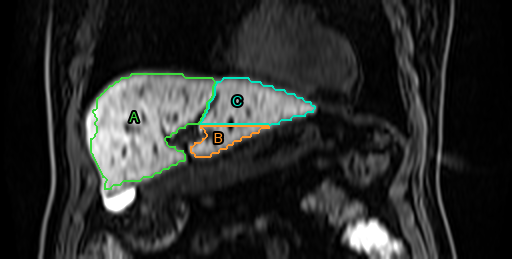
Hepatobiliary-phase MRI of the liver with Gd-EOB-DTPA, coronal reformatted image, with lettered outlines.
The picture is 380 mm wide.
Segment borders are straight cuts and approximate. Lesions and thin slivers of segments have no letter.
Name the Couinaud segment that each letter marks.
A: segment IV (left medial section)
B: segment III (left lateral section, inferior)
C: segment II (left lateral section, superior)